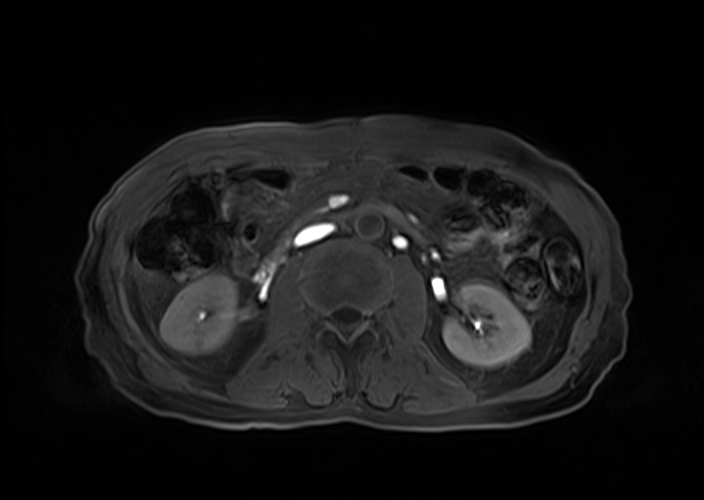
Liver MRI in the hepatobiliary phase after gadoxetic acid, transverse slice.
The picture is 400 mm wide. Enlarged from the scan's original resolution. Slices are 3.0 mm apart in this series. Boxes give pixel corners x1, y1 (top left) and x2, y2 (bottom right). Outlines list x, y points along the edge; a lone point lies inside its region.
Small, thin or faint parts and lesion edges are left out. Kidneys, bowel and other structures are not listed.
Located structures:
- Right back muscle group (paraspinal): x1=230 y1=350 x2=345 y2=403
- Left back muscle group (paraspinal): (386, 377)